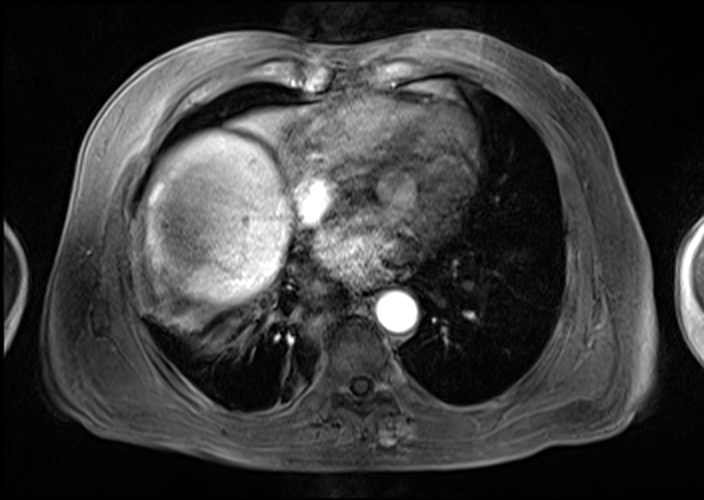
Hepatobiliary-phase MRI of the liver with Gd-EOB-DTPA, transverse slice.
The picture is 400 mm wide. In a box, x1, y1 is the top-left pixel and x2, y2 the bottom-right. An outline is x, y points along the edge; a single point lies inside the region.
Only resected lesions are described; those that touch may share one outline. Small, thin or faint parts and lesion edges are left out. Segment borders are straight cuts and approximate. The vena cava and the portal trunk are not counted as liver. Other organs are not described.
The liver is seen at outline 206,130 239,132 261,144 277,164 291,210 291,241 281,271 263,293 237,305 208,305 168,289 150,271 142,251 142,212 156,164 178,140. The hepatic lesion lies at outline 200,158 209,158 207,211 217,242 219,267 196,267 191,273 174,273 168,267 168,260 160,255 162,246 156,237 154,206 156,198 164,193 164,182 188,162, located in segment VIII, measuring 68 mm on this slice, hypointense to the surrounding liver.